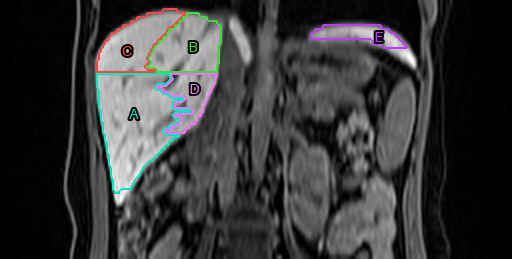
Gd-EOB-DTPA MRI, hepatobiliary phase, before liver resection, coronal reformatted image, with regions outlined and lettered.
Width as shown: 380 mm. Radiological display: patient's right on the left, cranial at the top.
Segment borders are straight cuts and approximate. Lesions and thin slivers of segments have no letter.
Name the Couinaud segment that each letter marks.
A: segment VI
B: segment VIII
C: segment VII
D: segment V
E: segment II